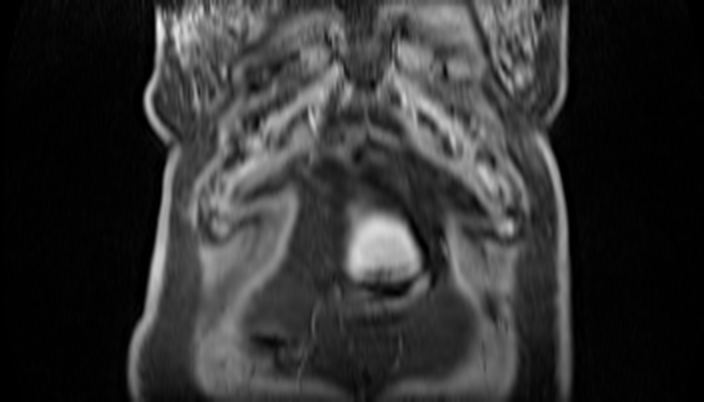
Liver MRI in the hepatobiliary phase after gadoxetic acid, coronal reformatted image.
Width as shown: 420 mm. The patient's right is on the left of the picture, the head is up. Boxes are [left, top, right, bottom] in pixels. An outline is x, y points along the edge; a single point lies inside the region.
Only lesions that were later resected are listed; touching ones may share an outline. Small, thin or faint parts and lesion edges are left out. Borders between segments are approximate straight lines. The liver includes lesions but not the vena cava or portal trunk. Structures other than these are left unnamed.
{"liver": "[342, 211, 419, 270]"}
No resected lesion lies on this slice.